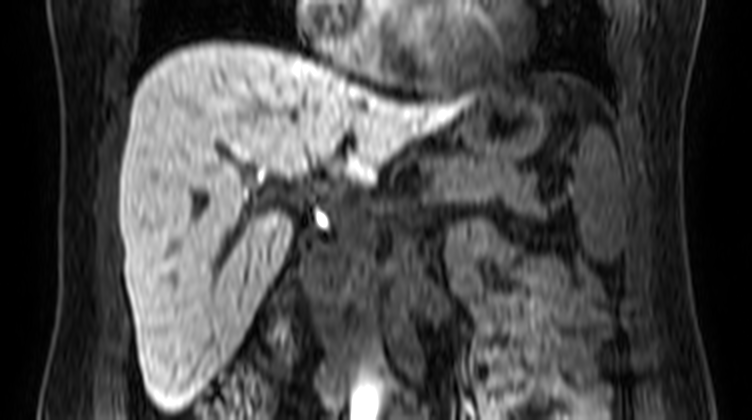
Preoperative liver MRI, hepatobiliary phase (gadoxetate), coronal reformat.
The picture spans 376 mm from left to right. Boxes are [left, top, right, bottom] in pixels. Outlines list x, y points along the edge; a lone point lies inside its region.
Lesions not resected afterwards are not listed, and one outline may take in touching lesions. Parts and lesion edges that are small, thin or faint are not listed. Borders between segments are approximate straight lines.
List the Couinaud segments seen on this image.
Segments 1, 2, 3, 4, 5 and 8.
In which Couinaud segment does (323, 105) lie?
Segment 4.